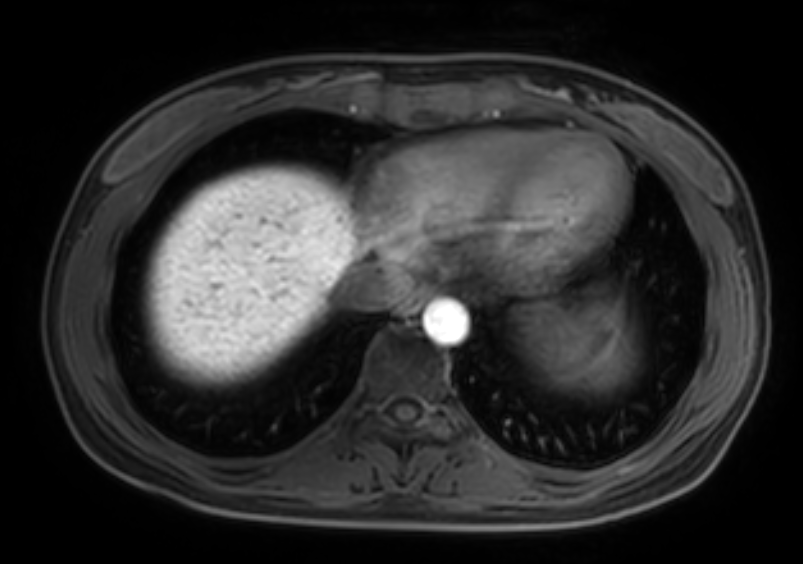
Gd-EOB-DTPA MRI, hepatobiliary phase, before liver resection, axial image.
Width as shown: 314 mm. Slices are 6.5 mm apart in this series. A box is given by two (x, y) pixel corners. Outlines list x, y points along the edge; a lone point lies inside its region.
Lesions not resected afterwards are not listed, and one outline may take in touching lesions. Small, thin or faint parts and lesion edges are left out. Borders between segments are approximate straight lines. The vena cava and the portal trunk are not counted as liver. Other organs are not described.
On this slice:
- Liver: (151, 169)-(352, 379)
This slice passes through no resected lesion.